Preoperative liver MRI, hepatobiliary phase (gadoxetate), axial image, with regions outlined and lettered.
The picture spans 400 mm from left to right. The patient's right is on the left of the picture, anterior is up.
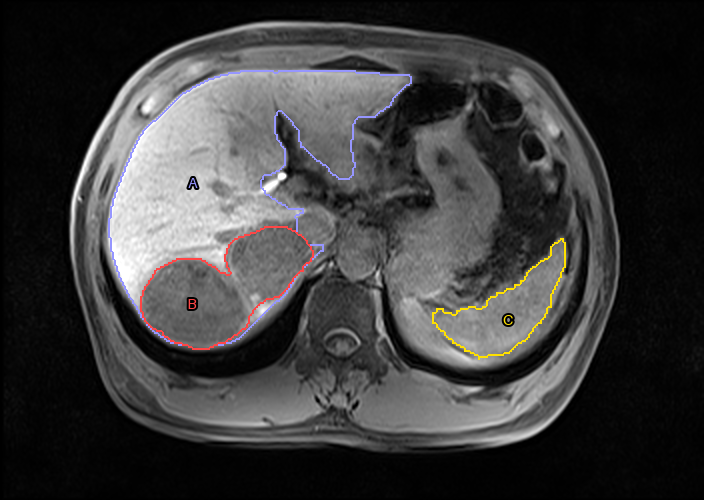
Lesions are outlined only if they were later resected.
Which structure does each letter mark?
A: liver
B: lesion (later resected)
C: spleen